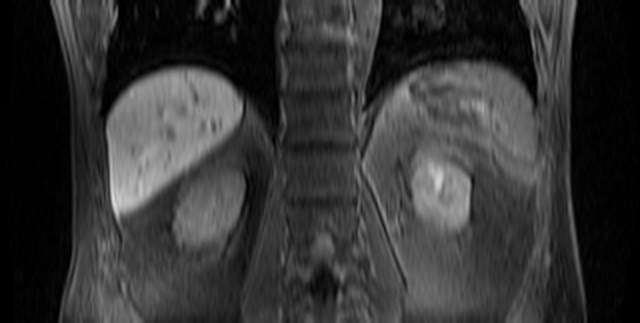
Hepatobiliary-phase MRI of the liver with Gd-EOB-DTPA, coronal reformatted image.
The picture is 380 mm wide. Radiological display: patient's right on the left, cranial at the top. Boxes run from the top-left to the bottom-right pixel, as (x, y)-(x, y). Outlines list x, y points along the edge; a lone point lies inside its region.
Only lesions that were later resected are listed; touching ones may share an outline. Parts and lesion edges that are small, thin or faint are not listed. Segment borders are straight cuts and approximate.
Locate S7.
Outline (156, 71) (211, 71) (213, 76) (220, 76) (227, 82) (237, 100) (120, 100) (135, 81) (144, 81) (147, 76) (154, 76).
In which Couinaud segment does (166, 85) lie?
S7.
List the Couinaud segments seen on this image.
S6 and S7.